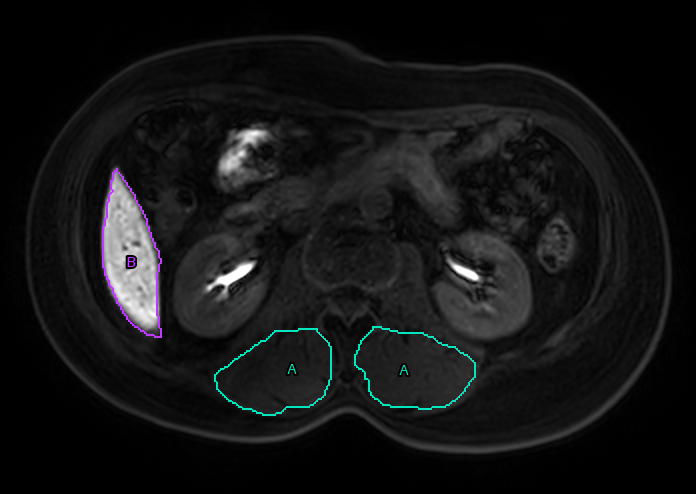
Preoperative liver MRI, hepatobiliary phase (gadoxetate), transverse slice, with regions outlined and lettered.
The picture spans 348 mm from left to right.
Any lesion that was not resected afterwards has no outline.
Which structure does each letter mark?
A: paraspinal muscle group
B: liver